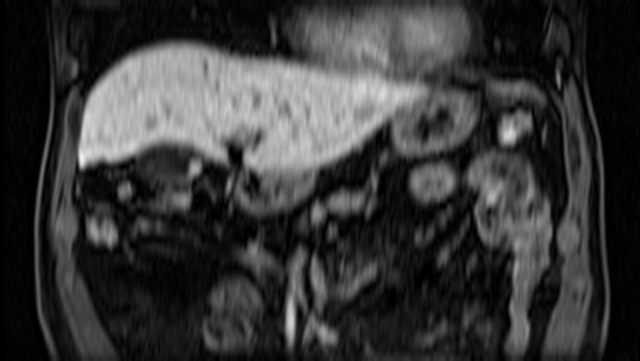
Liver MRI in the hepatobiliary phase after gadoxetic acid, coronal reconstruction from the axial series.
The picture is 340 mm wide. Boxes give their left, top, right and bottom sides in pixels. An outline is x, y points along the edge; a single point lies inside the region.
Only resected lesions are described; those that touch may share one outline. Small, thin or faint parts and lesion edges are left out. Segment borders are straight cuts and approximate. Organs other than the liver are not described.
{"Couinaud segment II": "outline (292, 62) (380, 68) (383, 73) (396, 73) (399, 79) (424, 79) (427, 88) (414, 101) (391, 106) (385, 114) (387, 122) (364, 140) (252, 140) (286, 105)", "Couinaud segment III": "outline (258, 141) (359, 141) (359, 145) (351, 148) (348, 157) (325, 163) (314, 174) (257, 174) (254, 168) (247, 168) (242, 159) (244, 148) (256, 147)", "Couinaud segment IV": "outline (167, 39) (206, 39) (209, 45) (220, 45) (231, 56) (264, 56) (267, 62) (291, 62) (291, 88) (285, 91) (285, 105) (251, 140) (227, 140) (226, 163) (213, 163) (198, 146) (177, 146) (174, 140) (166, 140)", "Couinaud segment V": "outline (78, 158) (125, 158) (125, 162) (124, 163) (99, 163) (97, 165) (97, 167) (93, 163) (90, 168) (79, 168) (78, 167)", "Couinaud segment VIII": "outline (164, 40) (163, 145) (145, 146) (142, 151) (133, 151) (130, 157) (78, 157) (80, 119) (84, 117) (90, 91) (98, 88) (104, 74) (123, 56) (140, 51) (143, 45) (162, 45)"}
No lesion that was later resected is cut by this slice.